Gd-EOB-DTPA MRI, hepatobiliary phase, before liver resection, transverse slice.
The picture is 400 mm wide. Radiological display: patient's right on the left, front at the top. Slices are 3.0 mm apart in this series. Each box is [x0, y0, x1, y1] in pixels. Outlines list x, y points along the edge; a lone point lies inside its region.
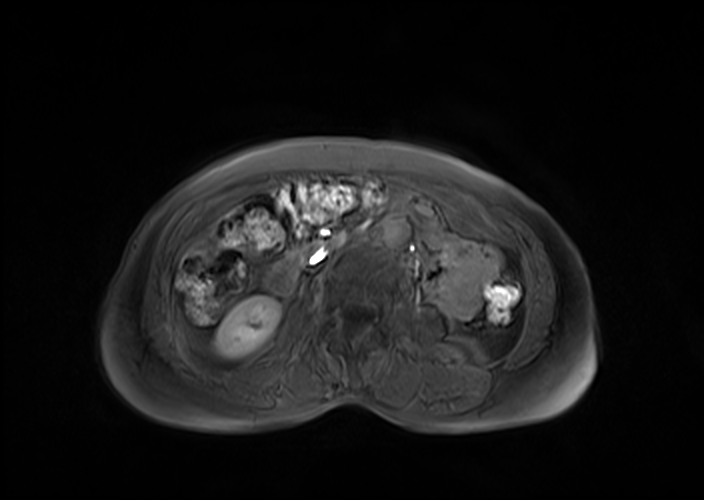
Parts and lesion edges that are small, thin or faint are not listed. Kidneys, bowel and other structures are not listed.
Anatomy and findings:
- Right paraspinal muscle group (erector spinae): (299, 374)
- Left paraspinal muscle group (erector spinae): (402, 378)